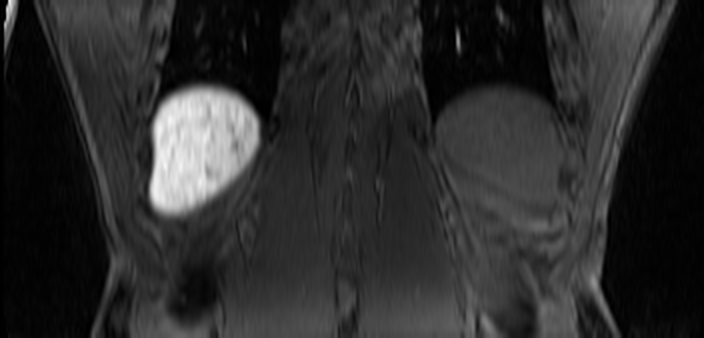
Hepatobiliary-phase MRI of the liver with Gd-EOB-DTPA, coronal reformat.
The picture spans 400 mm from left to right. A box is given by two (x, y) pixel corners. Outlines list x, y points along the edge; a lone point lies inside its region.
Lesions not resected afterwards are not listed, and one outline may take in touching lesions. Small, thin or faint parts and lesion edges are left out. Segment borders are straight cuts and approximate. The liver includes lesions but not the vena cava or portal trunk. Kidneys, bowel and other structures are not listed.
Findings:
- Liver: (150, 90)-(259, 216)
- Spleen: (442, 95)-(561, 205)
No resected lesion lies on this slice.